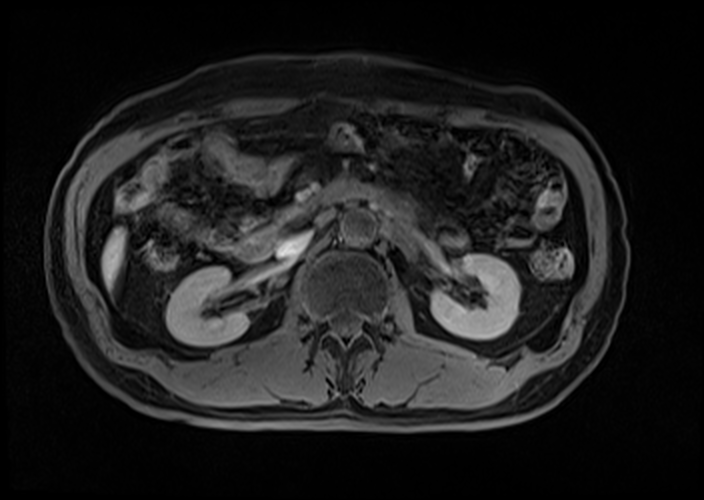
Gadoxetic acid (Gd-EOB-DTPA) enhanced liver MRI, hepatobiliary phase, axial slice.
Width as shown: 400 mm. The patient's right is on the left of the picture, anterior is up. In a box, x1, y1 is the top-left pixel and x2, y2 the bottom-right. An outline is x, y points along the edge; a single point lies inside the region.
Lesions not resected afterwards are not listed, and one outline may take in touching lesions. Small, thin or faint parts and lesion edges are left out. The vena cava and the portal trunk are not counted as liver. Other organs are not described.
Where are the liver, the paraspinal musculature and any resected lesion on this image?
The liver occupies x1=102 y1=226 x2=125 y2=289. Right paraspinal musculature: x1=174 y1=344 x2=337 y2=403. The left paraspinal musculature lies at x1=356 y1=344 x2=509 y2=407.
No resected lesion lies on this slice.